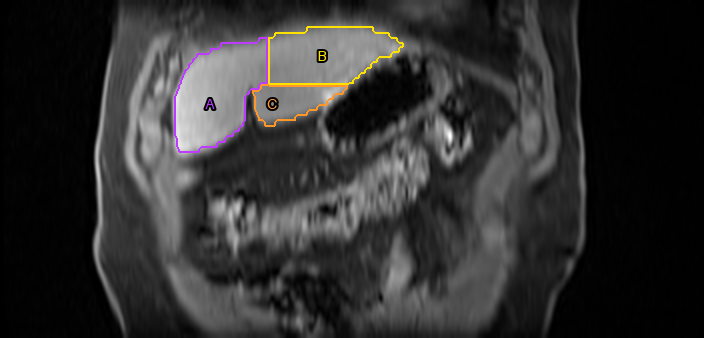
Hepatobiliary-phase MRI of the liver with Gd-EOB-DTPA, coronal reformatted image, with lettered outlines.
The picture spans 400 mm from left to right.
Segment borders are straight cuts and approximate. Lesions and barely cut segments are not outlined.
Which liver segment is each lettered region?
A: segment IV (left medial section)
B: segment II (left lateral section, superior)
C: segment III (left lateral section, inferior)